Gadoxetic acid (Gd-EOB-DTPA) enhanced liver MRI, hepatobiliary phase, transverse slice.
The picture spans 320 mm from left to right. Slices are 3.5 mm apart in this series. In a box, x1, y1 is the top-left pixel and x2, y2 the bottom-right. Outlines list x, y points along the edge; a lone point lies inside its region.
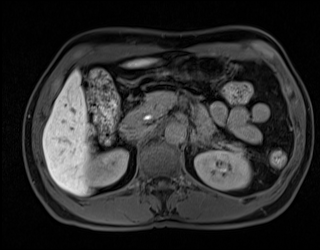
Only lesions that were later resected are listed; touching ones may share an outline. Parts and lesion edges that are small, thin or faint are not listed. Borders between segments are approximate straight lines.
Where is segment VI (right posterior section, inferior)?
Outline 43,140 85,140 87,142 89,156 86,182 95,193 84,196 75,195 66,191 54,181 45,162.
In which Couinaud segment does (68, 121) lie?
Segment V (right anterior section, inferior).
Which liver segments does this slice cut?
Segments V and VI.
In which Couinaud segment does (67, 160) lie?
Segment VI (right posterior section, inferior).
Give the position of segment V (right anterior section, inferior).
Outline 75,69 81,71 82,89 85,97 87,129 85,139 44,139 43,130 53,109 55,100 64,87 66,80.